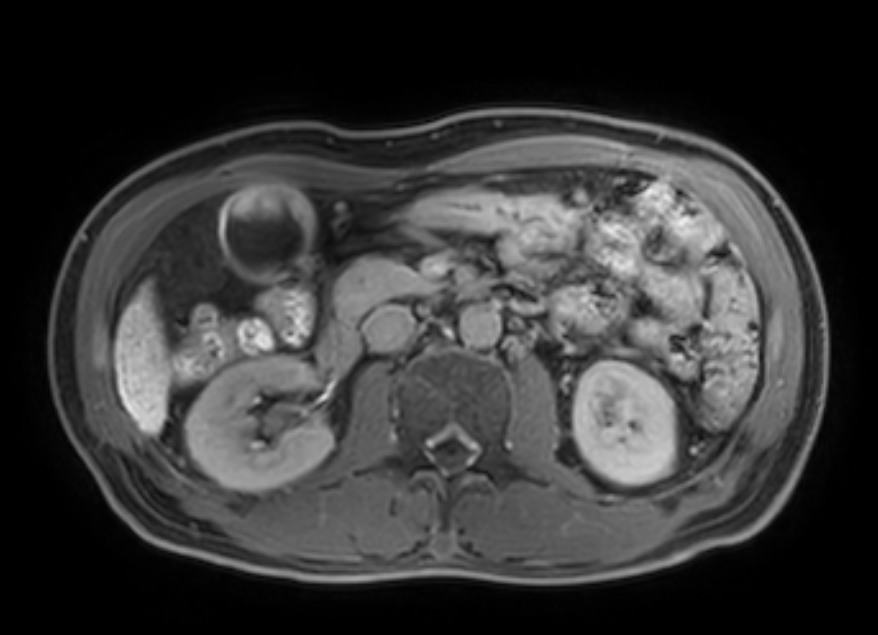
Preoperative liver MRI, hepatobiliary phase (gadoxetate), transverse slice.
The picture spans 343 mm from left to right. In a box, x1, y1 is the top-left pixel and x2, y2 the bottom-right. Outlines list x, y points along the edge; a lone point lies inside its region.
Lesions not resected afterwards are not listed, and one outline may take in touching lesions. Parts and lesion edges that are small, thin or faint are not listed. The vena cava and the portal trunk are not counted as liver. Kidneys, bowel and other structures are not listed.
The liver is seen at x1=117 y1=282 x2=170 y2=436. The right paraspinal muscle group occupies x1=247 y1=469 x2=437 y2=555. The left paraspinal muscle group lies at x1=453 y1=480 x2=659 y2=558.